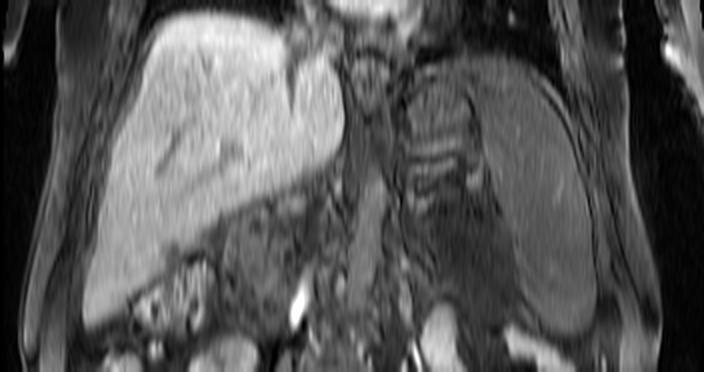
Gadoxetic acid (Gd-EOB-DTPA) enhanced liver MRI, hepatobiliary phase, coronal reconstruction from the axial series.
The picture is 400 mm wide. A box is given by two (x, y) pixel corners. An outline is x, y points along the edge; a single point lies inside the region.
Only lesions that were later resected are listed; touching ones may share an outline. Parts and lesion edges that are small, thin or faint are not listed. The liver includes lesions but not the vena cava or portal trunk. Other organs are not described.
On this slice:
- Liver: outline (195, 6) (226, 6) (276, 23) (293, 42) (293, 70) (304, 70) (315, 52) (330, 52) (343, 138) (324, 168) (307, 168) (294, 185) (262, 197) (229, 202) (192, 243) (171, 245) (165, 271) (143, 278) (142, 290) (109, 307) (104, 319) (83, 319) (112, 146) (136, 103) (156, 36) (173, 12)
- Spleen: (482, 70)-(597, 336)
This slice passes through no resected lesion.